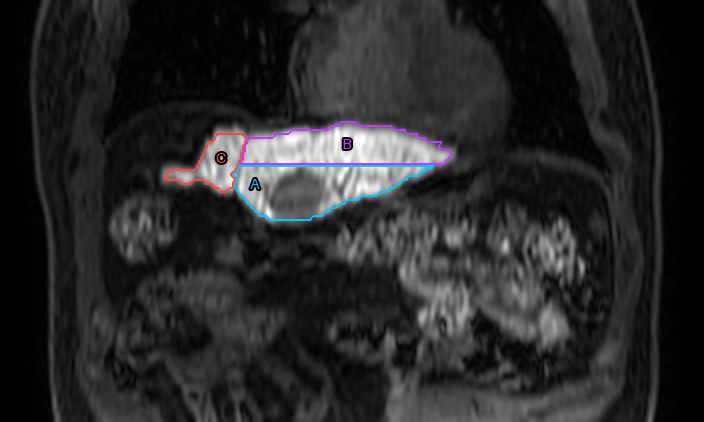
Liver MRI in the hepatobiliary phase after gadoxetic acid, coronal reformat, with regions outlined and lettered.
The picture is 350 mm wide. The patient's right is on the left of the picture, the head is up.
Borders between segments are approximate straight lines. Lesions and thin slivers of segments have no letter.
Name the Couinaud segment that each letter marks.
A: segment III (left lateral section, inferior)
B: segment II (left lateral section, superior)
C: segment IV (left medial section)